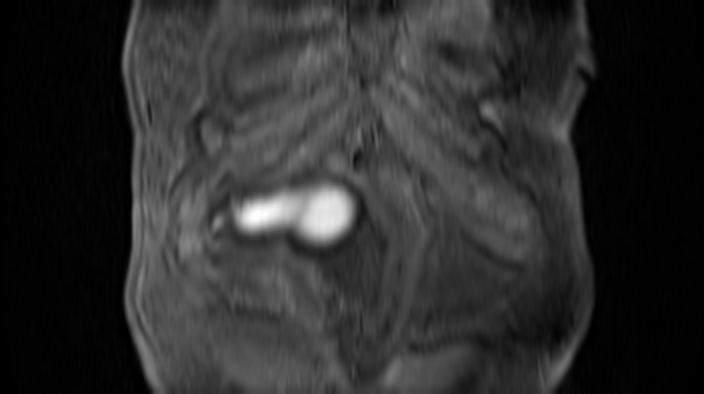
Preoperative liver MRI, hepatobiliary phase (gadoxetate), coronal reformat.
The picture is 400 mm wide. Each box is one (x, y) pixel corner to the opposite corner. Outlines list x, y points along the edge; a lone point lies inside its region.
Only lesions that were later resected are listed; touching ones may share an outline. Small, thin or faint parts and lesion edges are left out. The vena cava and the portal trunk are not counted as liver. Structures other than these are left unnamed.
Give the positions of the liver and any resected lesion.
The liver lies at (226, 185) to (357, 239).
No lesion that was later resected is cut by this slice.